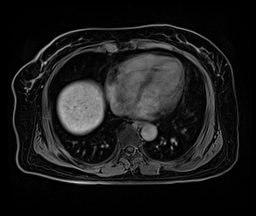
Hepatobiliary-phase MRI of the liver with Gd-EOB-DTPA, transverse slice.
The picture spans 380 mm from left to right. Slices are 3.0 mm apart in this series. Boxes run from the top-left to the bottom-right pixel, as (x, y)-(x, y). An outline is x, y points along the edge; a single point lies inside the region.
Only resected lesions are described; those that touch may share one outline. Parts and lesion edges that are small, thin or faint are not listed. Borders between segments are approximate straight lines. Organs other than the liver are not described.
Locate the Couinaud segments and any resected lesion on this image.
Couinaud segment IV lies at outline (79, 82) (92, 83) (97, 87) (99, 91) (101, 93) (101, 97) (103, 103) (102, 106) (60, 97) (61, 93) (65, 88) (72, 84) (78, 83). Couinaud segment VII lies at outline (96, 124) (97, 124) (95, 126) (94, 126) (89, 130) (87, 130) (84, 132) (74, 132) (71, 130) (73, 130) (74, 129) (76, 129) (77, 128) (81, 128) (82, 127) (86, 127) (87, 126) (91, 126) (92, 125) (95, 125). Couinaud segment VIII lies at outline (59, 98) (102, 107) (102, 117) (100, 121) (95, 124) (77, 127) (73, 129) (67, 128) (61, 120) (58, 112).
No lesion that was later resected is cut by this slice.